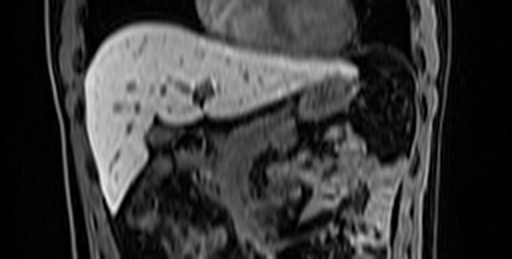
Hepatobiliary-phase MRI of the liver with Gd-EOB-DTPA, coronal reformat.
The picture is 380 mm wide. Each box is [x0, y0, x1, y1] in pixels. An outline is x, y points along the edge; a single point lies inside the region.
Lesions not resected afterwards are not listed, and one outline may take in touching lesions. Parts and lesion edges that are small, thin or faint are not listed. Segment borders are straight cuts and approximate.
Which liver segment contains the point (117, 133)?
Segment 5.
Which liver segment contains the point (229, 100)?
Segment 3.
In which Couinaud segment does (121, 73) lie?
Segment 8.
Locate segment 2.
Outline 228,49 257,49 259,53 283,53 285,57 327,57 329,61 347,61 349,65 353,65 355,75 323,76 310,84 216,84 226,67.
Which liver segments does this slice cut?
Segments 2, 3, 4, 5 and 8.